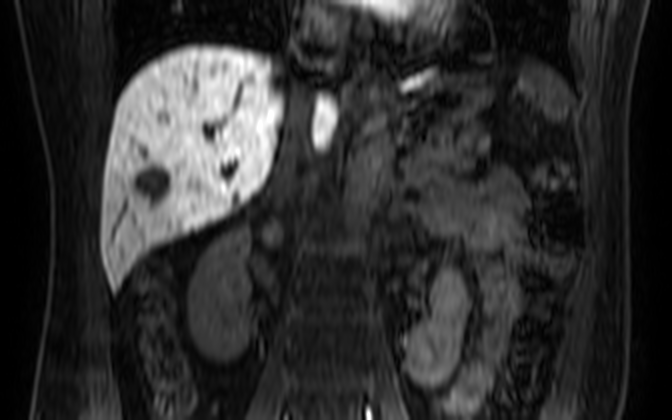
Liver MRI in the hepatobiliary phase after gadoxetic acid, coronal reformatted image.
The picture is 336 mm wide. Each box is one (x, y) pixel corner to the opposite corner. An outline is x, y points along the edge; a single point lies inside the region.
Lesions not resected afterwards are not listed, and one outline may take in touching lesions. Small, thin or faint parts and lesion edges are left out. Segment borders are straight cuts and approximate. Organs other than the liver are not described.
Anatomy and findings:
- Couinaud segment I: (310, 92) to (337, 151)
- Couinaud segment V: (102, 148) to (273, 287)
- Couinaud segment VIII: (110, 44) to (283, 147)
- Liver lesion: (132, 164) to (173, 203); located in Couinaud segment V; longest diameter 21 mm here; hypointense to the surrounding liver